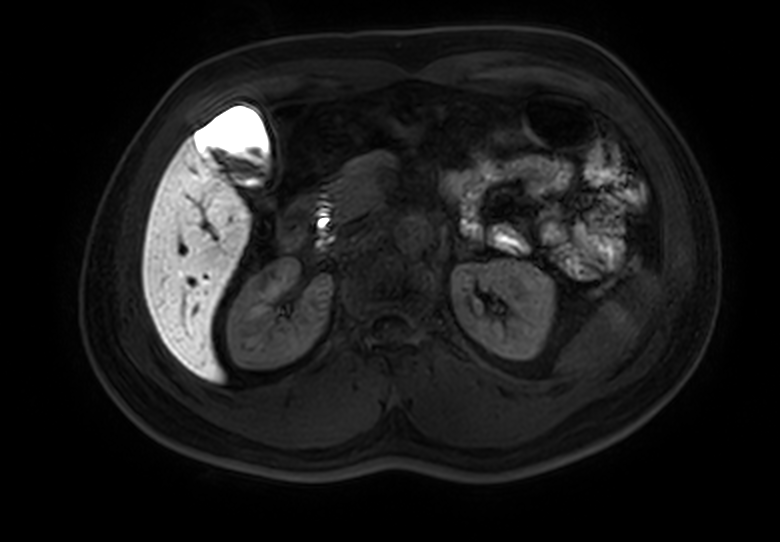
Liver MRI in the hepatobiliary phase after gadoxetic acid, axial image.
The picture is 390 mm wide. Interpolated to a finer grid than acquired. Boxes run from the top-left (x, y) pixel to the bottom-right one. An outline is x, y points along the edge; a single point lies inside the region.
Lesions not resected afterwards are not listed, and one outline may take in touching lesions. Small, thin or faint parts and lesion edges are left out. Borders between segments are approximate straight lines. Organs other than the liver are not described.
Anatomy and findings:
- Segment V: outline 182,140 191,140 201,159 227,182 241,202 247,218 245,237 231,277 142,293 142,232 152,203 152,190
- Segment VI: outline 222,278 231,281 215,312 209,345 223,383 212,385 192,375 162,347 152,327 144,292
No lesion that was later resected is cut by this slice.